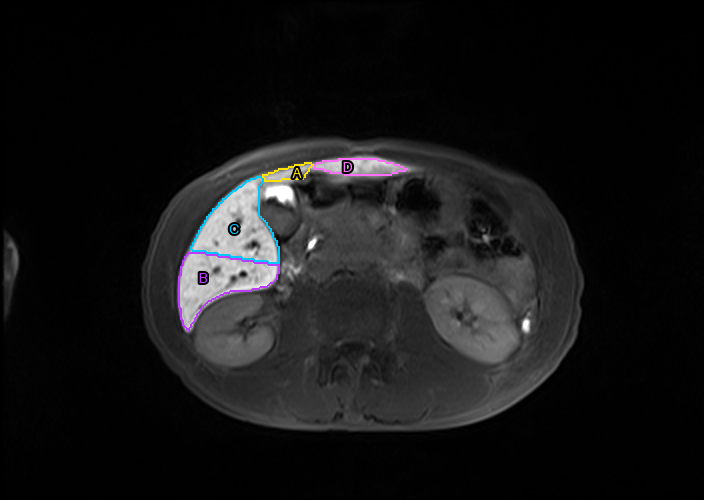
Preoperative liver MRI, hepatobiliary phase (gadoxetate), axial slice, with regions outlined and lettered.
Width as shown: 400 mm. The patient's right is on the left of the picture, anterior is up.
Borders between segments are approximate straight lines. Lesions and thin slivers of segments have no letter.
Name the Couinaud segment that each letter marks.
A: segment IV
B: segment VI
C: segment V
D: segment III